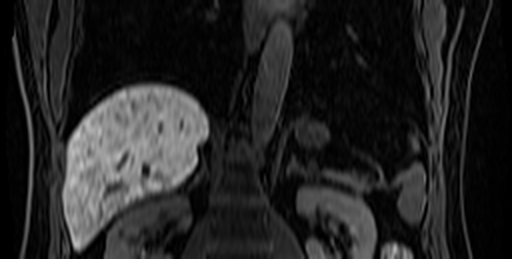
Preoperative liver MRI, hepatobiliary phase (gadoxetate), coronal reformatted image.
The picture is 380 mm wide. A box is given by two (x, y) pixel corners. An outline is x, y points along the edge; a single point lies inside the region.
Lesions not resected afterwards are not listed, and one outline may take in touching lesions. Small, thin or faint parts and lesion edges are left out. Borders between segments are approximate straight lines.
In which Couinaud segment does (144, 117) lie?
S7.
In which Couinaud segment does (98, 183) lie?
S6.
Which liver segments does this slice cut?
S6 and S7.